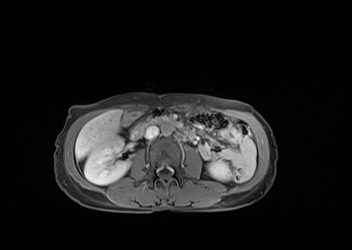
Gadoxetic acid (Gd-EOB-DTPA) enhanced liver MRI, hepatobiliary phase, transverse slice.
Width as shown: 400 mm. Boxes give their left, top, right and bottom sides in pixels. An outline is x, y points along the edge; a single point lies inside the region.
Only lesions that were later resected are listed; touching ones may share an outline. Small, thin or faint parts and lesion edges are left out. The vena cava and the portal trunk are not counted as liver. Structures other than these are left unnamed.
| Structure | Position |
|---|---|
| liver | outline (111, 110) (119, 110) (121, 112) (117, 130) (102, 142) (89, 149) (82, 158) (78, 158) (75, 155) (75, 143) (83, 127) (94, 118) |
| right paraspinal muscle group | left=105, top=186, right=159, bottom=207 |
| left paraspinal muscle group | left=168, top=184, right=219, bottom=206 |
This slice passes through no resected lesion.